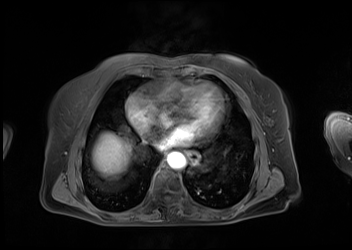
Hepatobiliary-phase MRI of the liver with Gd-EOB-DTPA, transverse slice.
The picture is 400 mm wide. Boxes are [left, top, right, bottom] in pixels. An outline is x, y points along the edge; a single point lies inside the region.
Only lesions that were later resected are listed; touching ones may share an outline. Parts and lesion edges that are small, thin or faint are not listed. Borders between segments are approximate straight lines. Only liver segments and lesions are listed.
Segment VII (right posterior section, superior) is seen at (111, 164). Segment VIII (right anterior section, superior) lies at (108, 145).